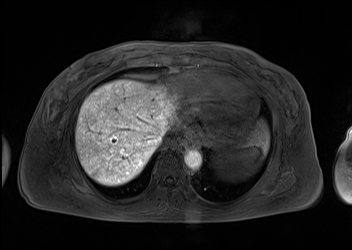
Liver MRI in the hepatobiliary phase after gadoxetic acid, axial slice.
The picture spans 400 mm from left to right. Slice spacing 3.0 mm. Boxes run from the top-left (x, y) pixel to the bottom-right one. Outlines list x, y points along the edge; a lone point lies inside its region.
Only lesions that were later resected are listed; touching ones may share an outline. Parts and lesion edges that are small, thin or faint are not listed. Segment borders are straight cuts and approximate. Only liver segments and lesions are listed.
{"segment II": "(171, 97)", "segment IV": "(130, 103)", "segment VII": "(116, 170)", "segment VIII": "(94, 138)"}